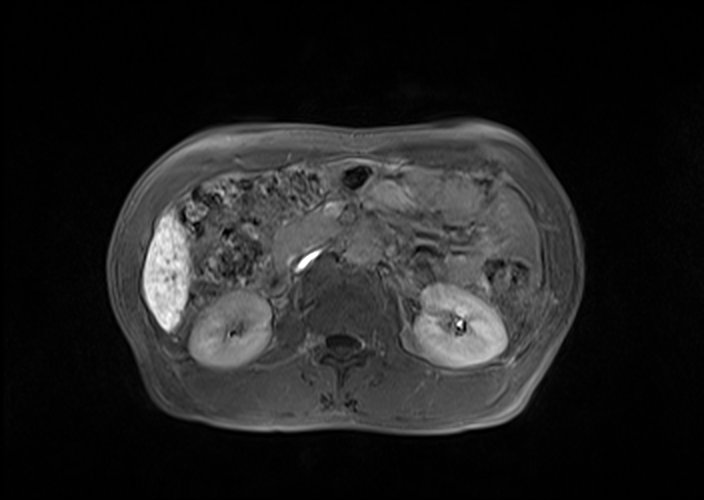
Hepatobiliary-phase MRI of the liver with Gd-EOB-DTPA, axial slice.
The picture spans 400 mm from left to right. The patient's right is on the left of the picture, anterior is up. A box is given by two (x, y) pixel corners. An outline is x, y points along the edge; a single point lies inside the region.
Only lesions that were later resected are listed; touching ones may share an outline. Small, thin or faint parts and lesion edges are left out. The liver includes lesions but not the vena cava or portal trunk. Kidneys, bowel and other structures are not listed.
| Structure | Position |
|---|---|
| liver | outline (166, 212) (175, 214) (185, 232) (189, 262) (187, 299) (179, 312) (179, 323) (171, 331) (162, 329) (142, 293) (146, 254) (156, 226) |
| right paraspinal muscle group (erector spinae) | (287, 389) |
| left paraspinal muscle group (erector spinae) | (390, 397) |
No lesion that was later resected is cut by this slice.